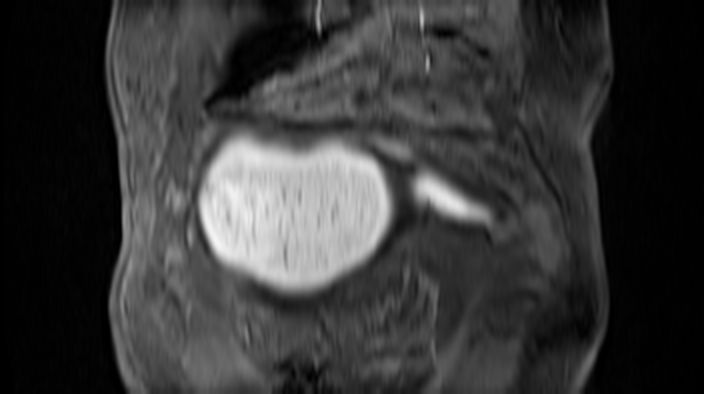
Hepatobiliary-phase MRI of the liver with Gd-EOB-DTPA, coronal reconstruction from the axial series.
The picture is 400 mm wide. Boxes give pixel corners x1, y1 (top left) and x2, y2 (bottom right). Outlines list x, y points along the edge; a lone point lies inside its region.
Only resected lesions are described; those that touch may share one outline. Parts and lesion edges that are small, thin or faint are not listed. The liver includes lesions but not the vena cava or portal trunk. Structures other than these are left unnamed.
The liver occupies box x1=194 y1=135 x2=393 y2=294 and outline 419,172 436,172 449,191 464,191 467,197 476,197 479,203 485,204 483,213 487,220 455,221 452,214 439,214 430,202 426,208 419,208 416,192 408,183 409,179 416,179.